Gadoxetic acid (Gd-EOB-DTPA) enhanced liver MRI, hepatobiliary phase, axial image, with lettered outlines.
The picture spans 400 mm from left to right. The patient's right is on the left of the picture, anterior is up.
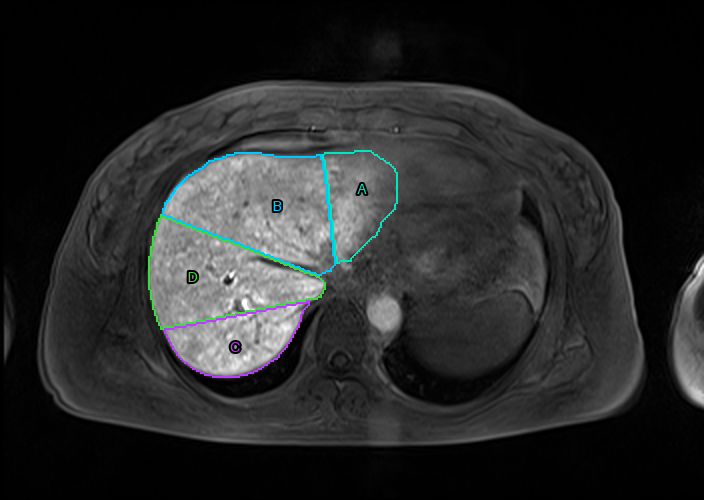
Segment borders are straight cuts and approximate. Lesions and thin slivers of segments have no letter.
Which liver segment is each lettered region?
A: segment II
B: segment IV
C: segment VII
D: segment VIII